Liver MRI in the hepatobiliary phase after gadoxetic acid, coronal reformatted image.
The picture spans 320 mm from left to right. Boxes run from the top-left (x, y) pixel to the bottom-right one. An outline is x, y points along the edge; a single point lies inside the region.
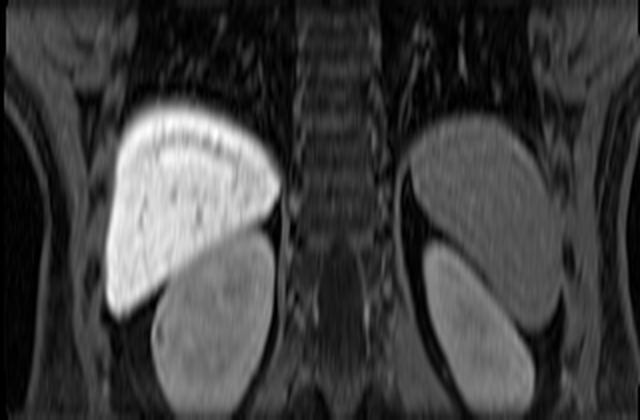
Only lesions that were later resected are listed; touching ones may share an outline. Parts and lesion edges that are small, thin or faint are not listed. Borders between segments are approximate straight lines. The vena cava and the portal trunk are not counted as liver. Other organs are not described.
Located structures:
- Liver: outline 147,112 204,112 207,119 222,119 237,133 246,133 267,155 277,194 256,223 207,244 176,272 167,272 134,307 113,314 106,292 106,246 118,155 126,134
- Spleen: outline 449,119 494,119 518,140 523,166 559,225 561,285 540,328 524,327 466,246 455,244 418,201 416,155 424,152 424,134